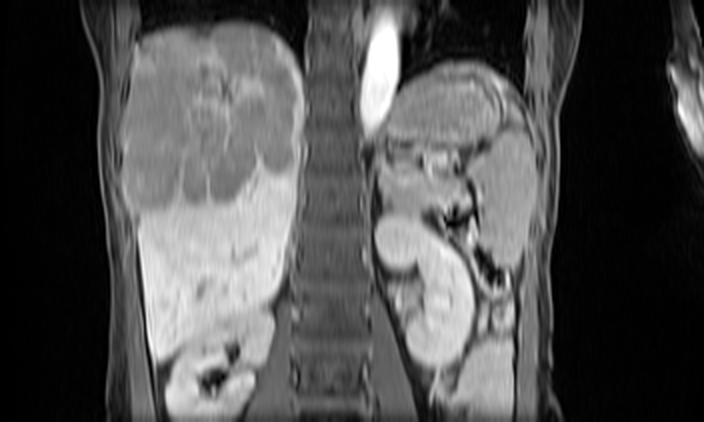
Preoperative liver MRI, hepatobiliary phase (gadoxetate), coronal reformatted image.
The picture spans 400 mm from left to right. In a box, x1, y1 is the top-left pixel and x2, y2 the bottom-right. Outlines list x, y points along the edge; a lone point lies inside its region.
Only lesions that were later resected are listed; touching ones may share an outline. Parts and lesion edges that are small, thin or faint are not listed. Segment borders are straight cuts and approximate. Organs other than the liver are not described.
Anatomy and findings:
- Segment VI (right posterior section, inferior): x1=138 y1=232 x2=289 y2=363
- Segment VII (right posterior section, superior): x1=120 y1=21 x2=303 y2=231
- Hepatic lesion: x1=122 y1=21 x2=301 y2=215; in segment VII; longest diameter 131 mm here; darker than the surrounding parenchyma